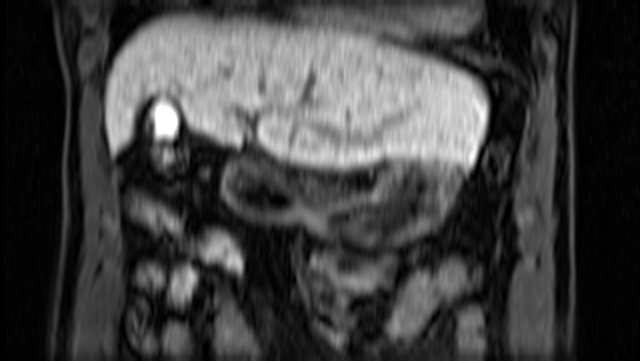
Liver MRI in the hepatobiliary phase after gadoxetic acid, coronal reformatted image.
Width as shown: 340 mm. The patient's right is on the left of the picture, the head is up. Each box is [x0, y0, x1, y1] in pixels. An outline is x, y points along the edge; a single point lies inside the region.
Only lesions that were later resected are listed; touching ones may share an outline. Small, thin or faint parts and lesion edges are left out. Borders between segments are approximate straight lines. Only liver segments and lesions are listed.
{"segment II": "(335, 61)", "segment III": "(333, 132)", "segment IV": "(224, 70)", "segment V": "(119, 125)", "segment VIII": "(136, 73)"}
No resected lesion lies on this slice.